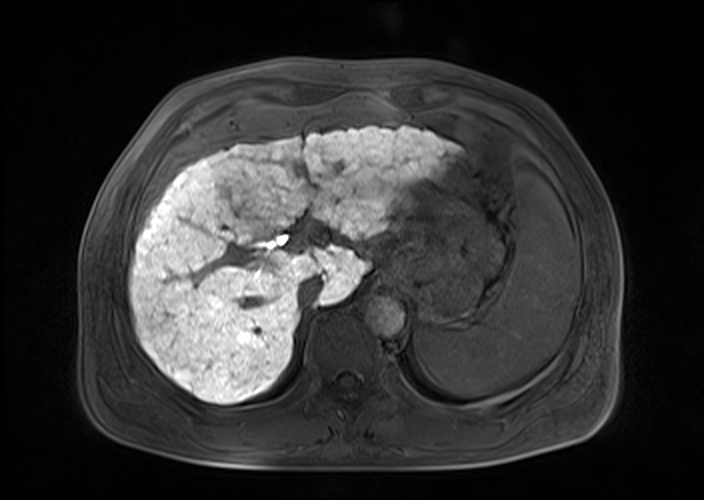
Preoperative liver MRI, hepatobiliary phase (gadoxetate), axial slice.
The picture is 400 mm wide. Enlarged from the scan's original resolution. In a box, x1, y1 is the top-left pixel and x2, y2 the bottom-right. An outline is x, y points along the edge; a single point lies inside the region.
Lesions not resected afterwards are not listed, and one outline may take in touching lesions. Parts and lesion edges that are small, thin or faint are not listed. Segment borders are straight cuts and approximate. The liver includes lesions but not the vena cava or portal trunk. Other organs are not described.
The liver lies at outline 362,124 425,128 465,153 402,187 383,233 348,239 312,217 302,149 309,203 271,237 294,256 345,246 371,267 335,305 316,301 317,275 299,282 291,357 269,389 208,403 162,373 136,335 130,278 136,236 168,186 240,144 299,138 301,146 310,132. The spleen is seen at outline 522,170 533,170 547,182 571,236 577,264 573,305 557,345 535,369 509,385 462,393 432,377 422,363 416,338 422,332 479,328 500,305 520,255 522,212 516,178.
This slice passes through no resected lesion.